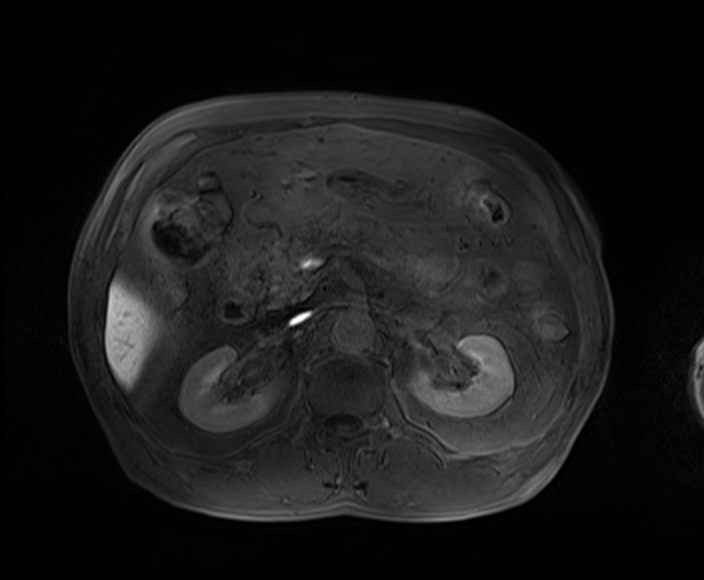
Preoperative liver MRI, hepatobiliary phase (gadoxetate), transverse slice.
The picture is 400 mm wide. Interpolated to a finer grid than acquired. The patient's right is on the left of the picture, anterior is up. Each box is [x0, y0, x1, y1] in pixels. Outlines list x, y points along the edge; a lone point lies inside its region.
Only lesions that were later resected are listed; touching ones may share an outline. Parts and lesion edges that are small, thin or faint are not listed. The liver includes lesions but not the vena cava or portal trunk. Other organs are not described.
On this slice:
- Liver: [106, 280, 153, 385]
- Right paraspinal muscle group (erector spinae): [194, 448, 339, 503]
- Left paraspinal muscle group (erector spinae): [358, 442, 499, 505]